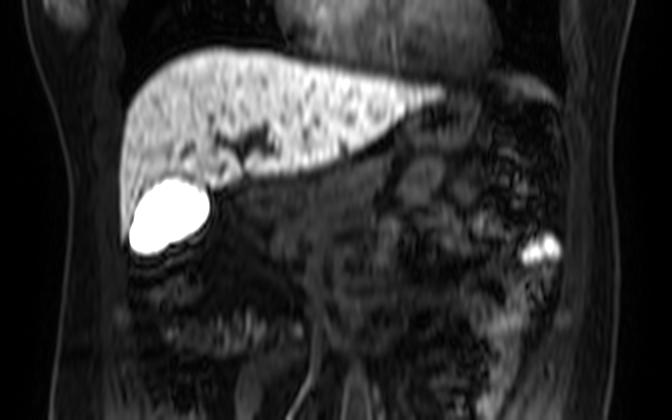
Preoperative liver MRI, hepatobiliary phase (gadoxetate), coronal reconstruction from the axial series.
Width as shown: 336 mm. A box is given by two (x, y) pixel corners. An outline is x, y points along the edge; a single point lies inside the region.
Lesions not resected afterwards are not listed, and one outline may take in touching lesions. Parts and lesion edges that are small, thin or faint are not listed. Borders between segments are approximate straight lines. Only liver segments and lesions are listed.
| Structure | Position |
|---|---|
| segment II | outline (298, 64) (392, 76) (407, 84) (432, 84) (443, 89) (443, 98) (411, 111) (390, 131) (280, 131) (298, 98) |
| segment III | outline (273, 132) (385, 134) (362, 147) (343, 151) (328, 163) (319, 163) (304, 171) (279, 171) (276, 175) (259, 175) (256, 171) (249, 171) (244, 166) (244, 157) (253, 152) (272, 152) (274, 145) (270, 136) |
| segment IV | outline (205, 48) (268, 52) (297, 64) (297, 98) (279, 131) (270, 135) (261, 127) (227, 145) (241, 169) (237, 182) (228, 187) (211, 187) (206, 179) (192, 175) (164, 175) (168, 161) (146, 150) (156, 130) (160, 72) |
| segment V | outline (124, 148) (145, 148) (151, 156) (166, 160) (167, 166) (161, 169) (163, 175) (153, 175) (147, 181) (149, 186) (141, 189) (133, 205) (129, 226) (123, 229) (121, 235) (122, 217) (118, 209) (122, 202) (120, 189) |
| segment VIII | outline (159, 72) (157, 118) (151, 146) (124, 147) (128, 113) (138, 93) |